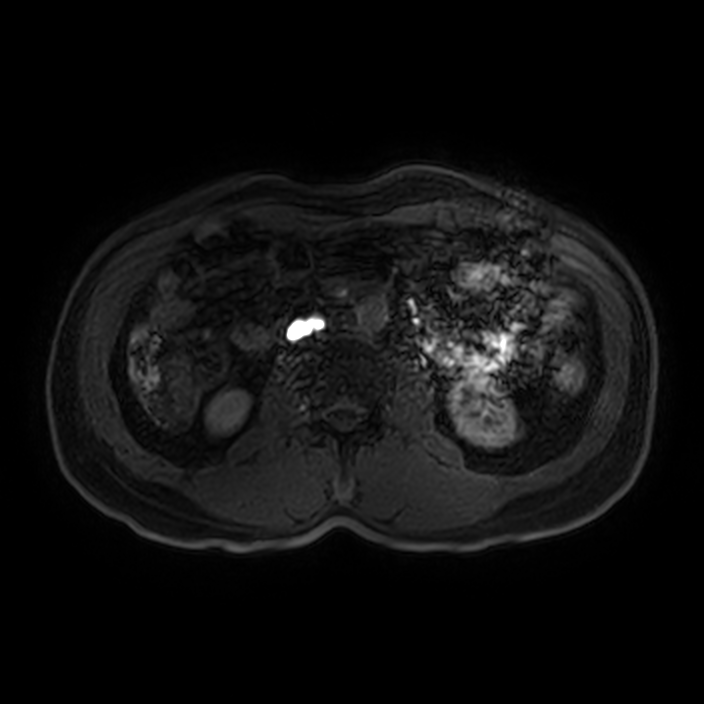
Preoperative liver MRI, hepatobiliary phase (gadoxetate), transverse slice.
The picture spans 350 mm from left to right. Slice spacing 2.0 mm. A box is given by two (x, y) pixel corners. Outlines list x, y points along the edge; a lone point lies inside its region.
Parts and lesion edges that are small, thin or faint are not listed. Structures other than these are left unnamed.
On this slice:
- Right paraspinal muscle group: outline (284, 440) (308, 452) (327, 448) (341, 458) (339, 471) (323, 486) (327, 505) (319, 511) (302, 515) (291, 523) (260, 523) (228, 515) (210, 505) (202, 495) (200, 480) (257, 464) (268, 455) (270, 444)
- Left paraspinal muscle group: outline (382, 440) (403, 440) (406, 446) (429, 452) (456, 470) (495, 478) (503, 484) (503, 497) (487, 515) (457, 529) (392, 525) (366, 511) (364, 484) (358, 481) (358, 448) (375, 446)